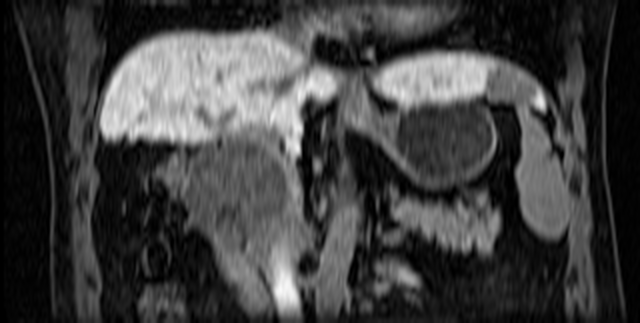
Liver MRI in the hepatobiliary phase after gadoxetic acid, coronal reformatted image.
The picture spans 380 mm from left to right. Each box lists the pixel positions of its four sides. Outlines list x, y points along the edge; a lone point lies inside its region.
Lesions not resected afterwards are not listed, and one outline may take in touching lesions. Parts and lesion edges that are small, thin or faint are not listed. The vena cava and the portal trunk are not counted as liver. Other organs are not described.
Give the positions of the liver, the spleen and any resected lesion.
The liver lies at outline (167, 30) (264, 30) (299, 56) (295, 76) (307, 80) (312, 71) (329, 71) (333, 77) (326, 100) (305, 97) (299, 155) (290, 155) (284, 132) (271, 127) (293, 162) (283, 167) (293, 193) (283, 215) (315, 238) (297, 261) (236, 256) (236, 246) (221, 246) (192, 225) (184, 205) (186, 167) (200, 140) (104, 134) (102, 112) (118, 66) and outline (429, 50) (474, 50) (477, 56) (489, 56) (491, 61) (505, 61) (507, 66) (517, 66) (539, 87) (545, 104) (513, 105) (510, 109) (508, 105) (491, 105) (484, 95) (475, 95) (472, 100) (437, 100) (434, 105) (403, 105) (400, 100) (391, 100) (378, 89) (376, 82) (386, 66) (392, 66) (394, 61) (406, 61) (408, 56) (426, 56). Spleen: outline (525, 111) (529, 116) (537, 117) (543, 134) (549, 137) (545, 142) (549, 147) (545, 155) (553, 157) (561, 172) (567, 210) (556, 236) (545, 236) (542, 231) (529, 226) (522, 210) (518, 167) (526, 155) (522, 119). Lesion 1 lies at outline (219, 126) (276, 131) (281, 137) (279, 150) (293, 162) (283, 167) (287, 190) (293, 193) (285, 198) (283, 215) (315, 238) (297, 261) (236, 256) (236, 246) (211, 241) (188, 220) (186, 167) (208, 139) (204, 132), longest diameter 94 mm here, hypointense to the surrounding liver. Lesion 2 occupies outline (494, 61) (505, 61) (507, 66) (517, 66) (529, 81) (535, 82) (539, 94) (534, 105) (513, 105) (510, 109) (508, 105) (490, 104) (484, 94) (484, 82) (488, 74) (484, 66) (492, 66), measuring 38 mm on this slice, hypointense relative to the liver.